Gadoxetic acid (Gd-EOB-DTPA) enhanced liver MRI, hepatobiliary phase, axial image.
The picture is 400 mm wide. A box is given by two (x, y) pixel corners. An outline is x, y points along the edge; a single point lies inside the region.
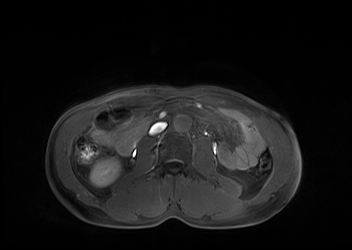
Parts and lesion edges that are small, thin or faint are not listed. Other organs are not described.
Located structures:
- Right paraspinal musculature: (148, 199)
- Left paraspinal musculature: (177, 179)-(240, 218)